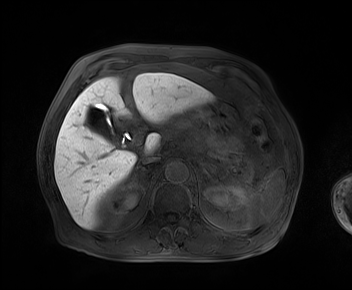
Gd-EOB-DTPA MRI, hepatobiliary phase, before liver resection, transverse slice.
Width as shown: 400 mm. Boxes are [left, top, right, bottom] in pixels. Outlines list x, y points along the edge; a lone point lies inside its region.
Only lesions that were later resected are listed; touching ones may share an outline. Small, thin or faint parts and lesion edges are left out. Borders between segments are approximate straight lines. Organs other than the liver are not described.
Segment 1 occupies [145, 132, 160, 153]. Segment 3 is seen at [133, 72, 215, 123]. Segment 4 is seen at outline 105,77 114,77 119,80 121,97 126,107 131,112 129,117 118,117 115,115 114,110 108,105 99,101 91,104 81,95 88,86. Segment 5 occupies outline 79,96 81,96 90,104 86,111 85,124 92,131 106,138 115,148 134,152 136,160 132,166 55,174 55,150 59,133 70,108. Segment 6: outline 127,167 132,167 132,171 124,182 112,189 99,201 97,205 95,228 87,229 79,225 63,199 56,181 56,175.
No lesion that was later resected is cut by this slice.